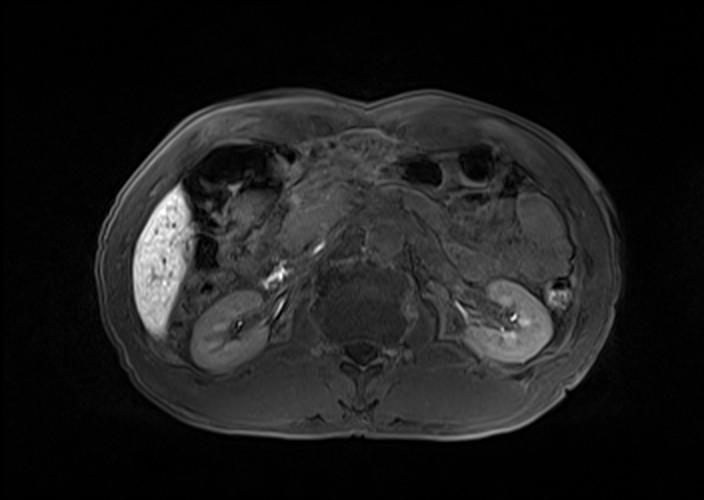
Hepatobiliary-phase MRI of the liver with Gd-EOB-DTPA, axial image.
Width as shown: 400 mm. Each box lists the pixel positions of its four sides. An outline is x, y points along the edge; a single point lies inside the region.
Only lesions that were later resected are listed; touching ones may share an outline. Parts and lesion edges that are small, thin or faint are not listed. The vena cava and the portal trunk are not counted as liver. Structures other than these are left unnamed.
The liver occupies left=132, top=184, right=195, bottom=339. The right paraspinal musculature occupies left=198, top=354, right=353, bottom=423. The left paraspinal musculature is seen at left=366, top=364, right=515, bottom=425.
This slice passes through no resected lesion.